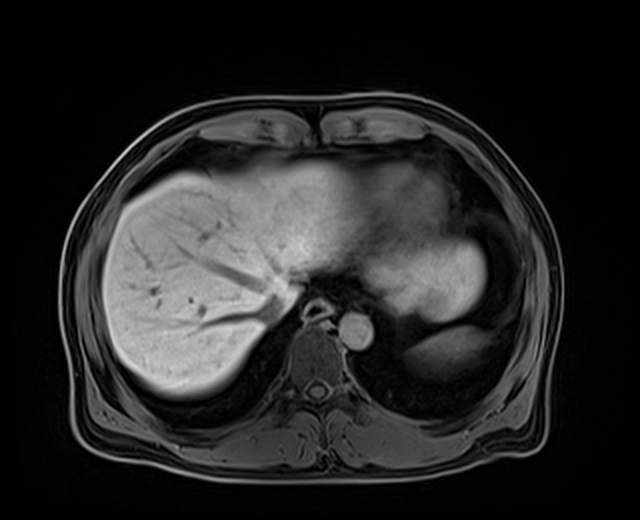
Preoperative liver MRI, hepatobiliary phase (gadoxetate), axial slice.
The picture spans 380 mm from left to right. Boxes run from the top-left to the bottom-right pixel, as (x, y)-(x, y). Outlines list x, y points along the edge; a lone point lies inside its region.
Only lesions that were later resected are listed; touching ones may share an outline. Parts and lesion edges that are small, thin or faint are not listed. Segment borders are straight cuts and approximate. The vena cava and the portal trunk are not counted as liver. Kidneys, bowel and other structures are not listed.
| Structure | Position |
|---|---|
| liver | (102, 156)-(355, 393) and (364, 242)-(483, 321) |
| spleen | (430, 332)-(487, 357) |